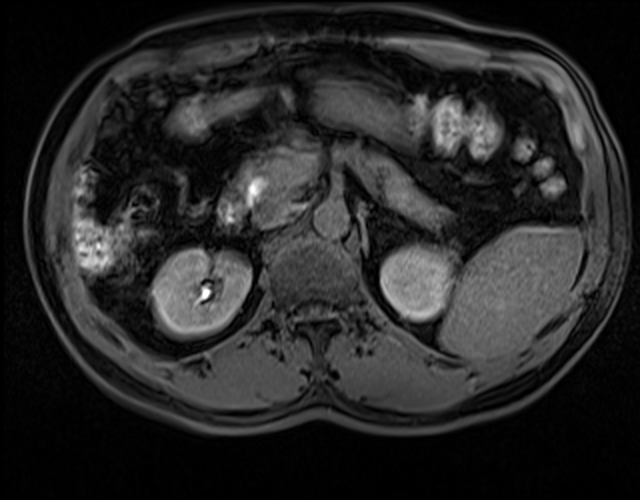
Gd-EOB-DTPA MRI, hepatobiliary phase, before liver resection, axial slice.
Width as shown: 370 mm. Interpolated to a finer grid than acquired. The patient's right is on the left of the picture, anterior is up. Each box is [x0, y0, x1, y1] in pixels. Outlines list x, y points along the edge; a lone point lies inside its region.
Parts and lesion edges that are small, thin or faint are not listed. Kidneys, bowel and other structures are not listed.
Anatomy and findings:
- Spleen: outline 524,232 569,232 577,238 579,255 565,291 559,301 505,351 491,357 452,353 442,343 442,324 448,319 452,304 456,303 462,276 488,246 505,240 506,236
- Right paraspinal muscle group (erector spinae): outline 262,334 272,342 305,340 311,348 311,365 299,370 307,385 300,385 291,401 222,405 194,399 176,389 174,370 201,380 204,368 212,367 212,360 247,348 248,342
- Left paraspinal muscle group (erector spinae): outline 344,334 368,344 372,336 383,334 418,364 481,373 447,397 429,403 360,399 340,389 340,372 328,365 334,340